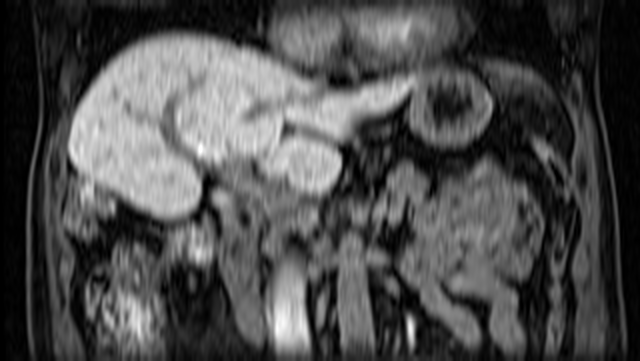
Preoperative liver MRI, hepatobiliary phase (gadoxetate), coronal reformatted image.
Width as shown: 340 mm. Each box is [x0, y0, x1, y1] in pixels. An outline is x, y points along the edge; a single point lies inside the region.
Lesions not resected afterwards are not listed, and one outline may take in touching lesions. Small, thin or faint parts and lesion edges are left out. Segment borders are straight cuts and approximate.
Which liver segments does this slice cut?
Segments I, II, IV, V and VIII.
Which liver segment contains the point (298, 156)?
Segment I.
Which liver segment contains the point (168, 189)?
Segment V.